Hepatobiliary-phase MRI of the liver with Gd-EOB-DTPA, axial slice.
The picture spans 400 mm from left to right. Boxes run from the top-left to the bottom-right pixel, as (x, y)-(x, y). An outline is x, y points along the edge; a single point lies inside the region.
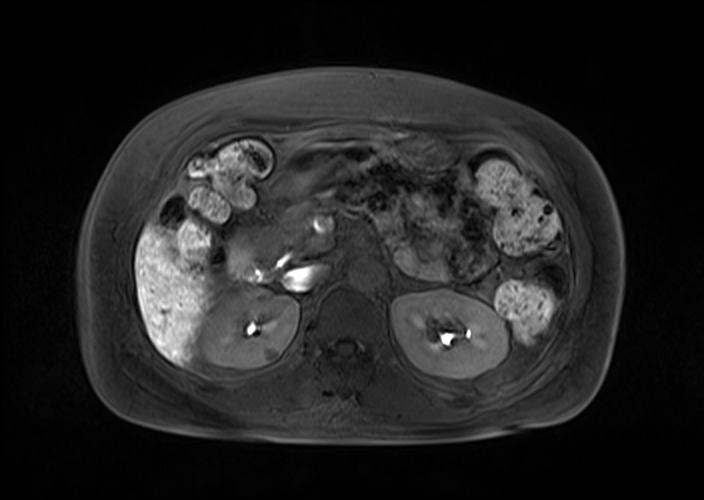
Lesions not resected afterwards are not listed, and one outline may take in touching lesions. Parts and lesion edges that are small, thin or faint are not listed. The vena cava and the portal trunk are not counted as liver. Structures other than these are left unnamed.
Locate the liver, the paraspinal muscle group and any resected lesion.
The liver lies at (134, 224)-(205, 365). The right paraspinal muscle group lies at (300, 387). The left paraspinal muscle group is seen at (390, 394).